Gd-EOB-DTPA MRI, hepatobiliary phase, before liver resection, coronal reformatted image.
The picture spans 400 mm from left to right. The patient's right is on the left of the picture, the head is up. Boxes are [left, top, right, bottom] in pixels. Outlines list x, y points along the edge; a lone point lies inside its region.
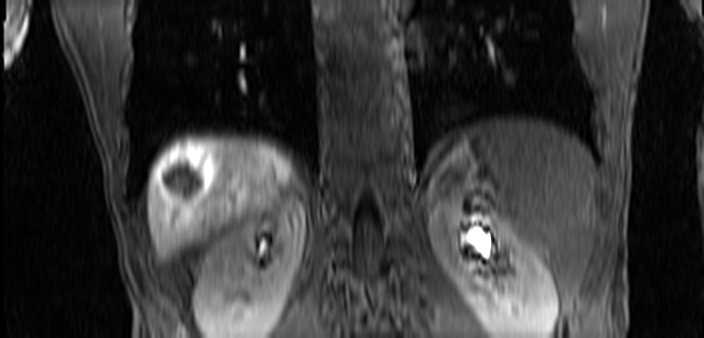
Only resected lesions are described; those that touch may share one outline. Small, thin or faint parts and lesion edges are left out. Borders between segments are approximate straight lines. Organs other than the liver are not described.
Segment VI (right posterior section, inferior) occupies outline 149,184 303,188 287,194 280,205 251,210 248,216 238,216 218,231 193,237 170,258 163,258 148,230. Segment VII (right posterior section, superior) is seen at [150, 132, 305, 184]. The lesion occupies [148, 137, 221, 205], located in segment VII, partly also segment VI, 50 mm across on this slice.